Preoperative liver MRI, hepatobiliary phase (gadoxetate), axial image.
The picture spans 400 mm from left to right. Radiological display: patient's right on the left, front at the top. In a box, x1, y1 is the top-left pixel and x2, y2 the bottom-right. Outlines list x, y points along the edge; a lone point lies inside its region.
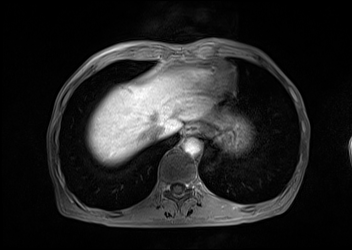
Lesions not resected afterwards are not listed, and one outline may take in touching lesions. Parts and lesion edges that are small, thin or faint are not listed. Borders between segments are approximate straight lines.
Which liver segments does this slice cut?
Segments I, II, IV, VII and VIII.
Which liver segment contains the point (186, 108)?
Segment II.